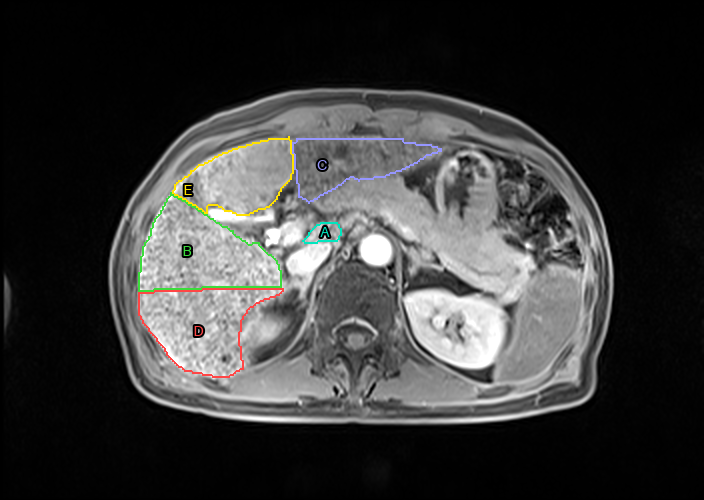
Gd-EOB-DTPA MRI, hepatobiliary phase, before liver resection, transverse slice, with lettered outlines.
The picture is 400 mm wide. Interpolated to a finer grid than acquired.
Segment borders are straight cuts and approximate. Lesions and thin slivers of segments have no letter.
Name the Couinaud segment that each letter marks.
A: segment I (caudate lobe)
B: segment V (right anterior section, inferior)
C: segment III (left lateral section, inferior)
D: segment VI (right posterior section, inferior)
E: segment IV (left medial section)